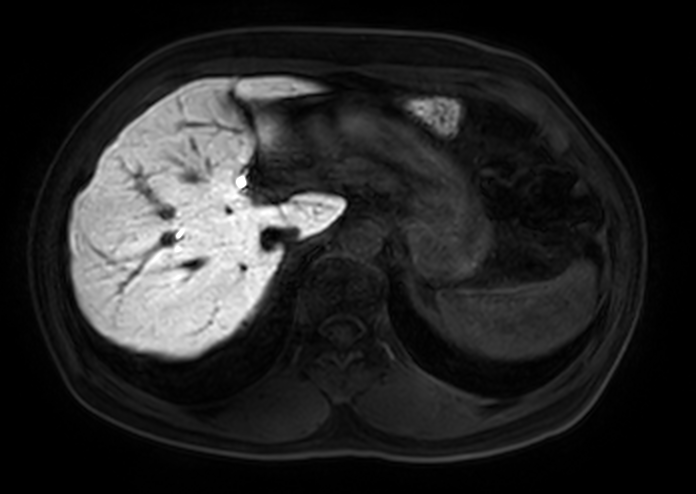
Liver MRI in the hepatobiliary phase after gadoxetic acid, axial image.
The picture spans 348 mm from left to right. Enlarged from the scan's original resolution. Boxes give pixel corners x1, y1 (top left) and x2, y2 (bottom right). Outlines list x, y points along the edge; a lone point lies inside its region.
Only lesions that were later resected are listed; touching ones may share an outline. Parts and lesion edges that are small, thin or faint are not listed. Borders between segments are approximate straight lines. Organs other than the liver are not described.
On this slice:
- Couinaud segment I: (308, 213)
- Couinaud segment III: (266, 87)
- Couinaud segment IV: (209, 106)
- Couinaud segment VII: (187, 311)
- Couinaud segment VIII: (161, 200)